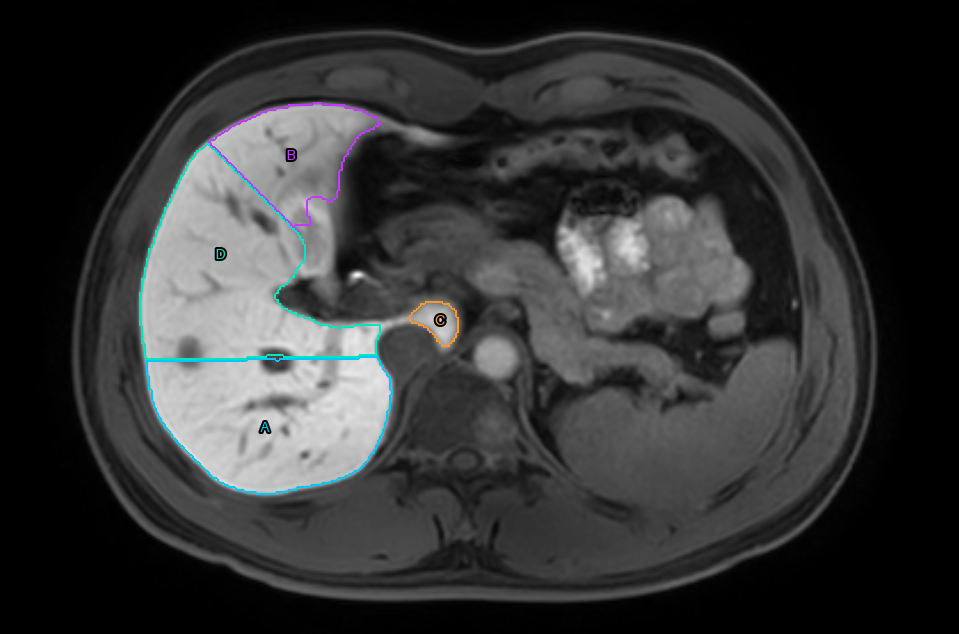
Gd-EOB-DTPA MRI, hepatobiliary phase, before liver resection, axial slice, with regions outlined and lettered.
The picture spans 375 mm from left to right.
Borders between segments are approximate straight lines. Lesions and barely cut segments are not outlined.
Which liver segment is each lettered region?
A: Couinaud segment VI
B: Couinaud segment IV
C: Couinaud segment I
D: Couinaud segment V